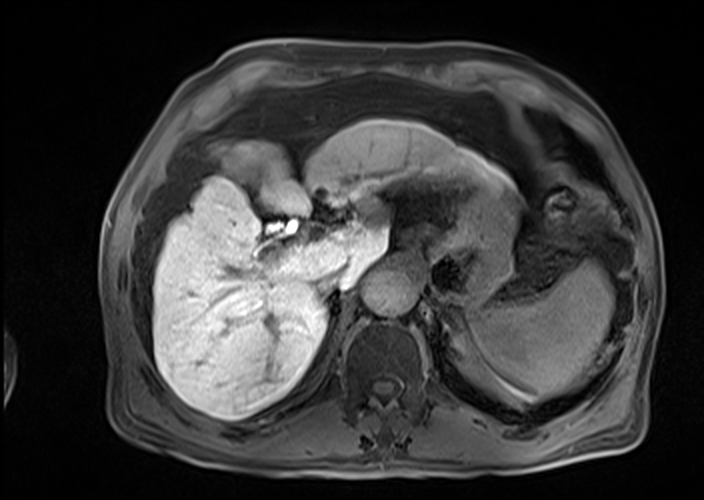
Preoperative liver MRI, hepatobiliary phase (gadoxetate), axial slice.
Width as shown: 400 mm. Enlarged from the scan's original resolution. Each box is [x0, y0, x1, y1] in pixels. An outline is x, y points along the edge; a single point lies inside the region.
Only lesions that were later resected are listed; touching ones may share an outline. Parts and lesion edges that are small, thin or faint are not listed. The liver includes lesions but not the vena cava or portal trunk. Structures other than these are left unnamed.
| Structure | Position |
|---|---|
| liver | [154, 120, 497, 419] |
| spleen | [472, 266, 609, 389] |
| lesion | [360, 200, 387, 227]; longest diameter 17 mm here; darker than the surrounding parenchyma |